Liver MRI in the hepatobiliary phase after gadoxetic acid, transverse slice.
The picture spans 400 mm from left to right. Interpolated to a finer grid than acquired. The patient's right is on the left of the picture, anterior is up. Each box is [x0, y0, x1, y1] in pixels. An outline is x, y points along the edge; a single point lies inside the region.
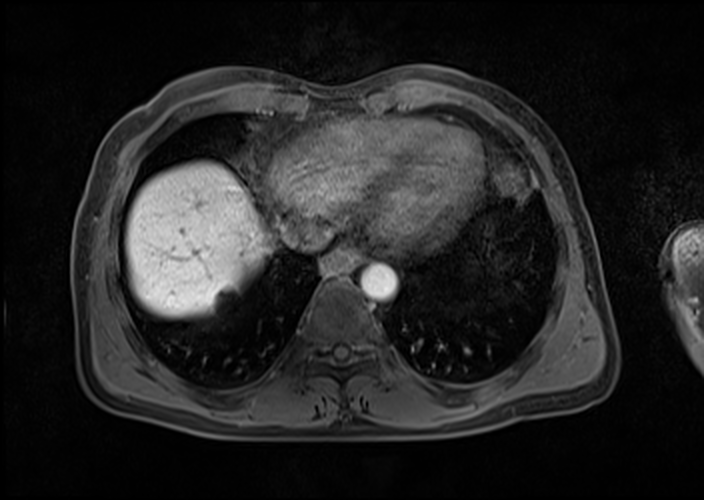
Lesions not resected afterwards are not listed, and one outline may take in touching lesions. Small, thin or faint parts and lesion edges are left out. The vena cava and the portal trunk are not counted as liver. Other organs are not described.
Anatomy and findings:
- Liver: [124, 162, 269, 317]